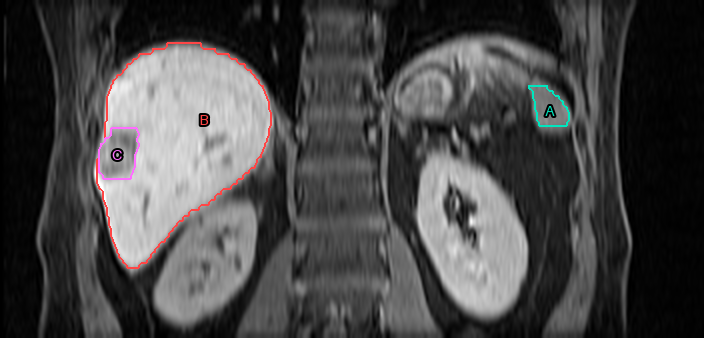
Hepatobiliary-phase MRI of the liver with Gd-EOB-DTPA, coronal reformat, with regions outlined and lettered.
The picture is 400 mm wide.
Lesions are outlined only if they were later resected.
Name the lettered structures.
A: spleen
B: liver
C: liver lesion (later resected)